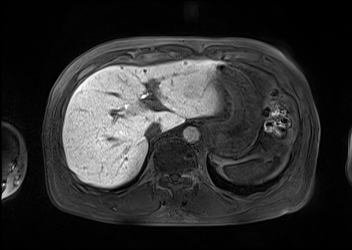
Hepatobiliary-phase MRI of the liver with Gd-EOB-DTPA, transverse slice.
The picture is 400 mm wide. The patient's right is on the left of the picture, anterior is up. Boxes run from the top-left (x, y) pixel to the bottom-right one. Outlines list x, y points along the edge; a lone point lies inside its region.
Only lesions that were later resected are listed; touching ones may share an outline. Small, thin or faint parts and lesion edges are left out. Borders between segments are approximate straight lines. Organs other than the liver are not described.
Segment I (caudate lobe): outline 149,111 171,111 183,117 184,120 183,122 172,128 162,131 161,125 158,122 152,122 150,120. Segment III (left lateral section, inferior): outline 187,60 219,62 214,67 210,76 210,81 217,98 216,108 210,114 184,117 170,110 161,102 157,95 160,82 154,77 153,66. Segment IV (left medial section): outline 110,66 152,66 153,77 143,84 143,95 139,98 138,101 104,68. Segment VII (right posterior section, superior) is seen at outline 130,135 143,135 147,143 147,150 138,171 129,179 113,186 100,186 83,181 69,167 63,138 119,137. Segment VIII (right anterior section, superior) lies at outline 102,69 107,71 148,111 148,118 151,122 143,134 63,137 65,115 73,94 87,78.
No lesion that was later resected is cut by this slice.